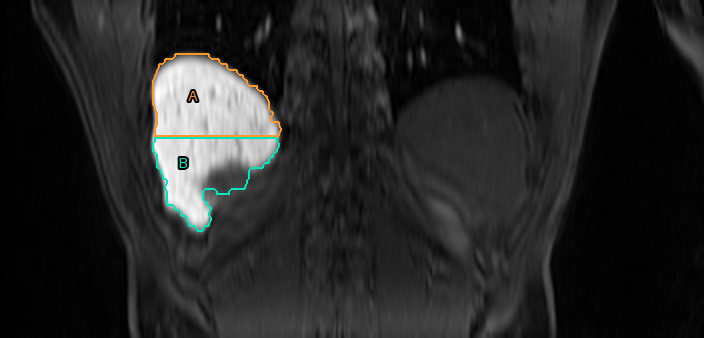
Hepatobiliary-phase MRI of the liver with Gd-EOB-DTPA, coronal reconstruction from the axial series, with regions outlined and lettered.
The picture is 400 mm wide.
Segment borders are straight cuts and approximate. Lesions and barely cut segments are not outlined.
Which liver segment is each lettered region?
A: segment 7
B: segment 6